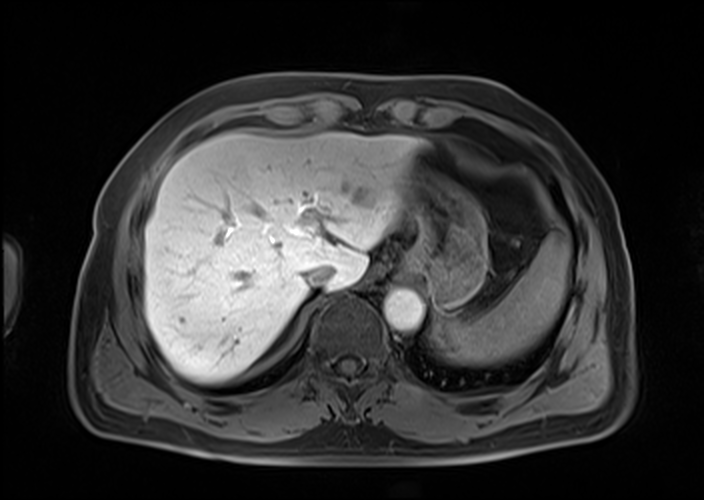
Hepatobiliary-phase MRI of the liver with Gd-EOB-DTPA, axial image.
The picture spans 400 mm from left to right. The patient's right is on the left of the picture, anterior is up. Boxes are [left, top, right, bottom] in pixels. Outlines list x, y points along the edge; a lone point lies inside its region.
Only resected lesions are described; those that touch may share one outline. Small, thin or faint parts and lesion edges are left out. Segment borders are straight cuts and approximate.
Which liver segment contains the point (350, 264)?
Segment I (caudate lobe).
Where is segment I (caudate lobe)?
Outline 326,242 332,246 341,244 350,250 367,254 369,263 365,271 349,287 326,291 326,282 330,276 337,274 338,270 333,265 318,265 317,269 314,269 310,252.
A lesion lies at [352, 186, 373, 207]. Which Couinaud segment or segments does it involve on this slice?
Segment II.
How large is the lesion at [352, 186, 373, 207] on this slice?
About 14 mm.
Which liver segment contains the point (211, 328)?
Segment VII (right posterior section, superior).
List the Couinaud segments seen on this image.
Segments I, II, IV, VII and VIII.